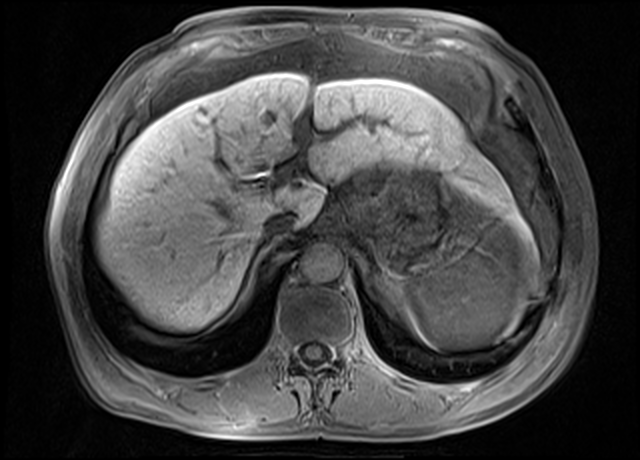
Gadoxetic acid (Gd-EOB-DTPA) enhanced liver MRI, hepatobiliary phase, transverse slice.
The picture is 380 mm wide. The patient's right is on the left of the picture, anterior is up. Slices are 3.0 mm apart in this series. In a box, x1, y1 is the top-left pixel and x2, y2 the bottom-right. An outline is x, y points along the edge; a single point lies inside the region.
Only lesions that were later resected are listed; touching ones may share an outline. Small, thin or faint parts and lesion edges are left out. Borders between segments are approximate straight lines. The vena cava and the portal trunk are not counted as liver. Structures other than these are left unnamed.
Anatomy and findings:
- Liver: box x1=98 y1=72 x2=325 y2=329 and outline 370,78 409,84 451,112 465,141 489,162 505,184 513,207 527,230 527,237 501,207 458,185 445,169 433,163 398,163 380,159 358,165 339,179 322,179 314,171 312,150 334,137 333,129 322,129 314,119 316,88 326,82
- Spleen: x1=408 y1=222 x2=519 y2=349